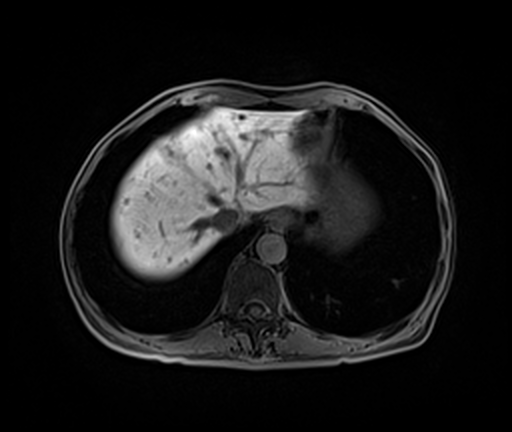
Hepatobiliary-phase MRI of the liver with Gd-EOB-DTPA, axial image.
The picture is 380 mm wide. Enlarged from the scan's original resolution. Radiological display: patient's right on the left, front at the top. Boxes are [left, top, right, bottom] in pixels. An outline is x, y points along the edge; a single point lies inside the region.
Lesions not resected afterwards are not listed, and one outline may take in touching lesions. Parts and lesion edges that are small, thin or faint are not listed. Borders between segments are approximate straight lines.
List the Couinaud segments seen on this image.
Couinaud segments II, IV, VII and VIII.
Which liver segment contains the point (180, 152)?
Couinaud segment IV.
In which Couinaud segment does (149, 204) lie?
Couinaud segment VIII.
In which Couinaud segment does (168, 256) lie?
Couinaud segment VII.